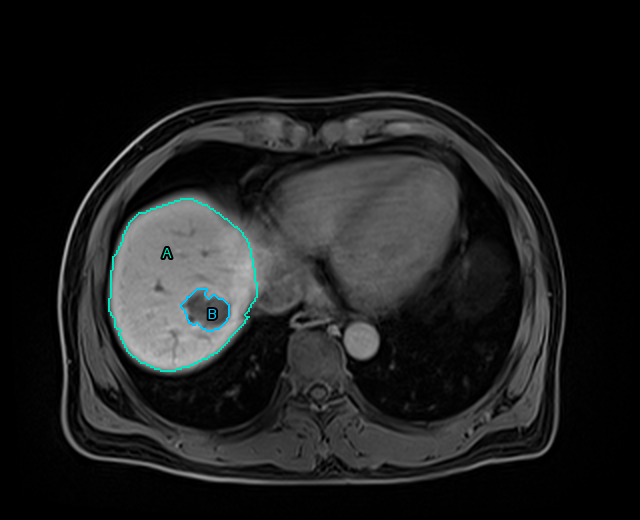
Gd-EOB-DTPA MRI, hepatobiliary phase, before liver resection, transverse slice, with regions outlined and lettered.
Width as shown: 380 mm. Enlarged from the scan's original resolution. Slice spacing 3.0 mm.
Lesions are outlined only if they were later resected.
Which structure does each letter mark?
A: liver
B: lesion (later resected)